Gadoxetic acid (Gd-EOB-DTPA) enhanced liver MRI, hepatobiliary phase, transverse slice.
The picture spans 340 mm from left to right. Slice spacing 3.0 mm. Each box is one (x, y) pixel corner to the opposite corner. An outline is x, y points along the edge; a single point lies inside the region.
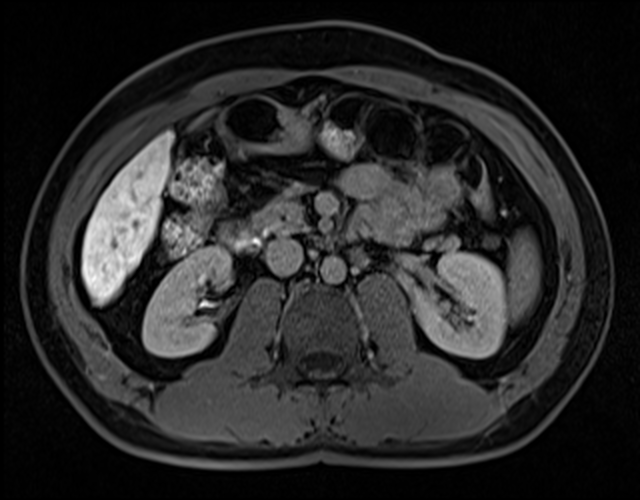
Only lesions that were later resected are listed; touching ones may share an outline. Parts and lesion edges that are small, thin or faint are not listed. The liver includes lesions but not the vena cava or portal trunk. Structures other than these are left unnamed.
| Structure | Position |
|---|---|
| liver | outline 166,132 171,134 169,167 149,241 121,285 107,299 98,301 90,293 82,273 82,250 90,218 118,172 |
| spleen | outline 522,232 529,236 529,241 533,242 535,248 535,287 533,288 533,295 527,298 525,307 516,315 512,311 514,292 510,287 510,272 508,270 510,269 510,256 514,255 512,244 |
| right paraspinal musculature | outline 196,378 215,378 238,390 273,388 278,400 294,394 309,394 313,400 313,417 299,437 285,443 180,435 158,419 156,400 170,386 189,384 |
| left paraspinal musculature | outline 438,380 475,384 493,402 493,417 477,429 433,439 384,437 360,443 334,429 332,398 336,394 367,394 |